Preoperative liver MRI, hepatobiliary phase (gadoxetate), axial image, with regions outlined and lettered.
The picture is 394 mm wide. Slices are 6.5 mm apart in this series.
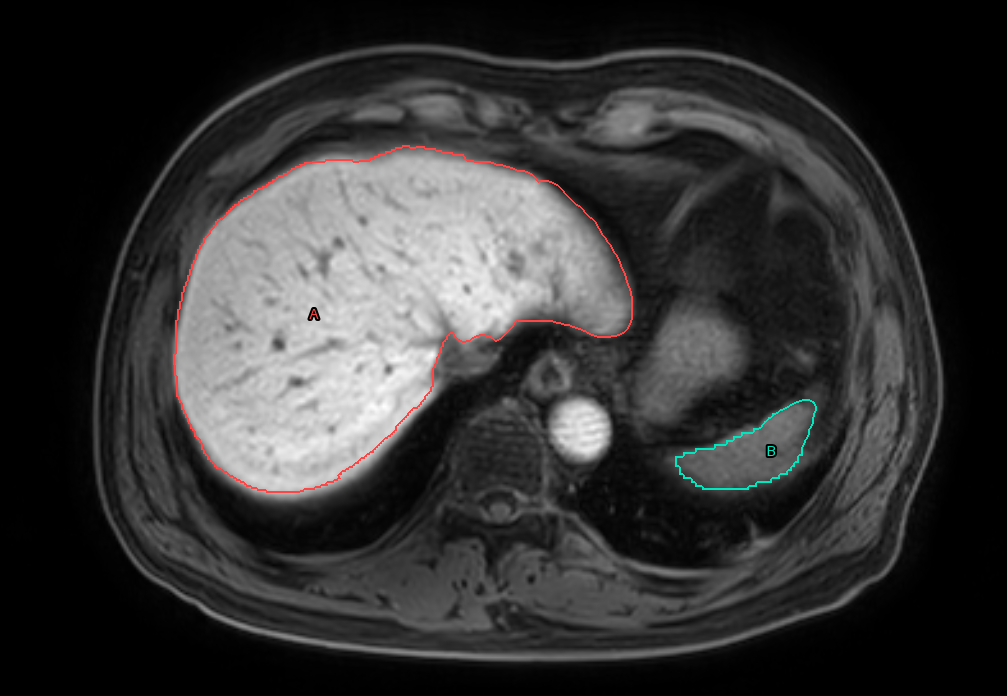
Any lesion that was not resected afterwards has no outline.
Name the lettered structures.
A: liver
B: spleen